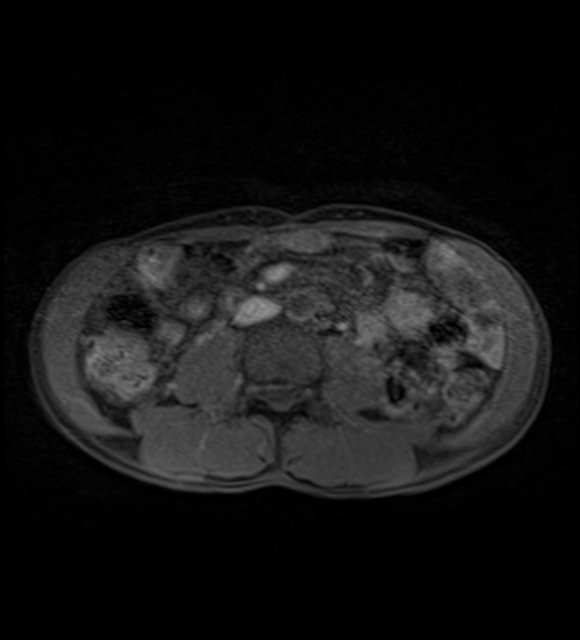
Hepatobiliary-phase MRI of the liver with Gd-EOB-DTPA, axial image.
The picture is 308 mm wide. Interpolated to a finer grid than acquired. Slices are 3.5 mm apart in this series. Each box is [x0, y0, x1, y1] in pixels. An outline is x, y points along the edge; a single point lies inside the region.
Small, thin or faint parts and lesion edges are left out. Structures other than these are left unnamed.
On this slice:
- Right paraspinal musculature: [140, 416, 271, 475]
- Left paraspinal musculature: [286, 424, 415, 485]